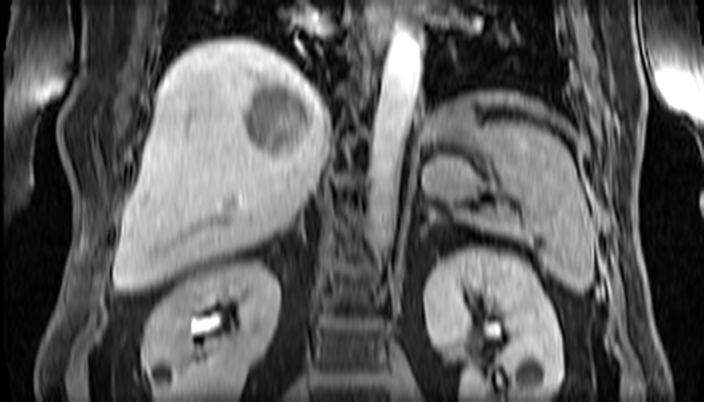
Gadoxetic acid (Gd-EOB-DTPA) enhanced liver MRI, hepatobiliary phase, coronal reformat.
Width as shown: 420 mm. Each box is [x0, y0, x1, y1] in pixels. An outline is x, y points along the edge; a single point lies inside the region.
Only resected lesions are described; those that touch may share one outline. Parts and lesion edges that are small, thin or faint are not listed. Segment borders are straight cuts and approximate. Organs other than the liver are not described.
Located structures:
- Segment V (right anterior section, inferior): outline 141,165 207,166 207,169 195,170 188,180 151,180 148,185 136,185
- Segment VI (right posterior section, inferior): [114, 165, 319, 290]
- Segment VII (right posterior section, superior): outline 205,45 264,50 303,81 317,101 323,126 319,165 217,165 214,155 204,154 200,121 194,116 236,116 238,111 179,110 160,100 168,99 164,81 174,66
- Segment VIII (right anterior section, superior): outline 159,105 177,106 179,111 237,111 236,115 193,116 195,121 199,121 197,134 203,142 199,149 205,156 215,157 214,165 142,164 140,152 144,149 144,142 150,134 150,121
- Liver lesion: [240, 80, 309, 155]; lying in segment VII; measuring 49 mm on this slice; hypointense to the surrounding liver